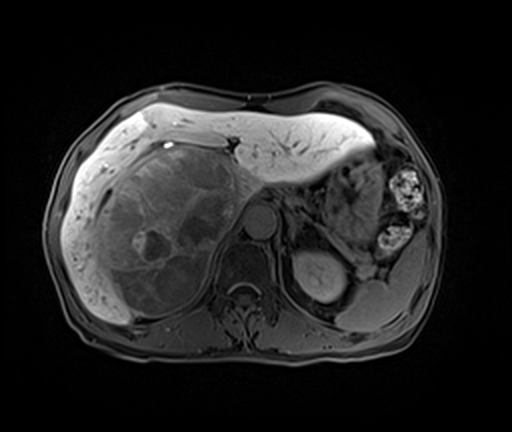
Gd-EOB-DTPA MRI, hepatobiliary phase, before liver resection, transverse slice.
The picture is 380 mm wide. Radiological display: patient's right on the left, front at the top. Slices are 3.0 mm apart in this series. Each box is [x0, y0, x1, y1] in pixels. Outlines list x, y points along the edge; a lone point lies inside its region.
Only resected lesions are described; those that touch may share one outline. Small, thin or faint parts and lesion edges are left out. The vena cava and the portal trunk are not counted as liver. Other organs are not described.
{"liver": "outline 158,102 206,110 279,112 284,116 296,112 347,116 373,134 375,147 342,157 307,181 264,183 239,204 235,225 213,252 209,273 199,293 167,315 138,315 133,323 122,327 94,313 84,303 62,257 60,228 70,209 70,186 76,172 96,153 112,130", "spleen": "outline 420,230 425,232 425,263 409,299 397,315 369,329 348,329 336,325 336,316 346,311 362,282 387,282 390,279 392,270", "right paraspinal muscle group (erector spinae)": "outline 202,306 209,310 209,319 216,330 218,320 235,312 243,324 243,337 236,337 224,329 223,333 233,342 231,345 210,345 201,351 142,347 134,341", "left paraspinal muscle group (erector spinae)": "outline 282,312 291,312 320,336 327,336 336,342 351,342 351,345 327,351 276,351 273,347 260,349 254,343 260,335 260,330 256,329 250,335 250,316 263,314 267,327 273,328", "focal liver lesion": "outline 178,146 199,146 233,162 241,201 231,223 215,240 209,258 209,273 197,293 171,313 150,317 136,313 118,295 106,265 106,242 122,182 150,158; measuring 134 mm on this slice; darker than the surrounding parenchyma"}